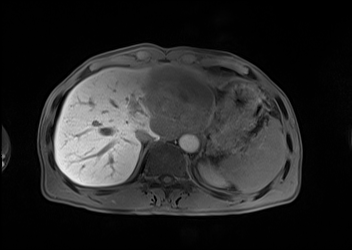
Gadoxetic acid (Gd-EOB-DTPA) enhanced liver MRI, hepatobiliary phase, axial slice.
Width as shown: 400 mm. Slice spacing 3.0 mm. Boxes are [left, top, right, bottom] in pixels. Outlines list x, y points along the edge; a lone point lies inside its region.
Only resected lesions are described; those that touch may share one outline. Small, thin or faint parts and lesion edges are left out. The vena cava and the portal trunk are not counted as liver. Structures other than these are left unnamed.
The liver lies at outline 152,65 180,65 189,68 211,86 215,112 208,128 202,131 185,130 173,137 159,134 157,140 140,128 135,136 140,147 134,168 127,178 106,186 82,185 71,180 59,168 54,155 55,128 69,93 81,81 101,71. The spleen lies at outline 273,120 277,121 281,132 282,162 275,174 263,186 254,191 245,190 224,172 220,167 220,162 232,157 243,157 245,153 256,144 261,132 268,127. The lesion lies at outline 158,65 176,65 187,68 198,73 211,86 214,92 215,108 205,128 185,130 173,137 166,137 152,130 150,126 152,111 143,102 145,95 143,85 150,71, measuring 91 mm on this slice, darker than the surrounding parenchyma.